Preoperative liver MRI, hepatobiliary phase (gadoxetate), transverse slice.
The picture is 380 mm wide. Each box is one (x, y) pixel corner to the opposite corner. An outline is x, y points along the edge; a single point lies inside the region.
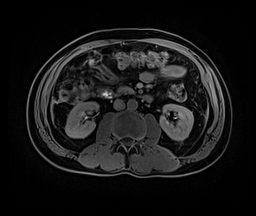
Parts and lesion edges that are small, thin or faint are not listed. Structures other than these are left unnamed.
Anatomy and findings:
- Right back muscle group (paraspinal): outline 103,148 109,148 111,150 108,153 111,156 113,153 124,155 123,165 114,169 106,170 101,167 99,163 95,165 93,168 89,168 78,162 77,158 81,155 96,154
- Left back muscle group (paraspinal): outline 146,148 159,157 178,161 178,166 171,171 164,171 162,169 155,168 152,168 149,171 140,171 132,165 131,159 134,154 143,157 145,155 144,151